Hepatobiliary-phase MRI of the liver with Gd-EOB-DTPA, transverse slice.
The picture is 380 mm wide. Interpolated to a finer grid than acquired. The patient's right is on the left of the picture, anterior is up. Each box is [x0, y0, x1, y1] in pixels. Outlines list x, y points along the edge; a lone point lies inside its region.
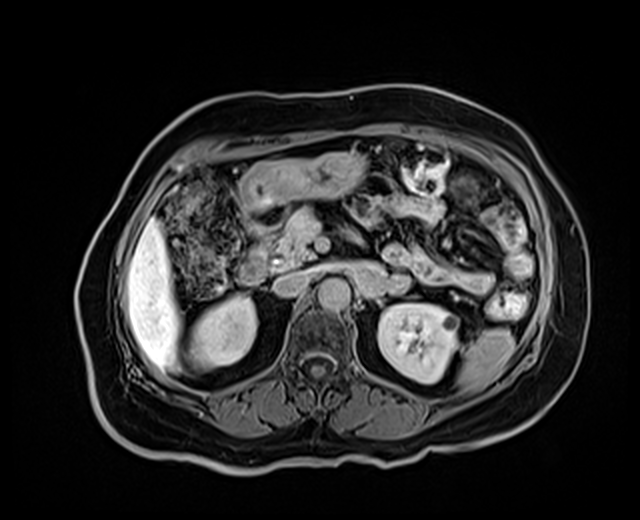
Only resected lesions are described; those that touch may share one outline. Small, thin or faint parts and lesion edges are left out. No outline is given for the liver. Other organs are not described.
The spleen lies at outline 496,332 501,332 509,338 511,351 495,364 485,379 477,383 462,383 460,376 464,373 468,352 477,346 484,336. The right paraspinal muscle group (erector spinae) lies at outline 268,382 281,382 288,402 298,392 311,392 311,411 300,413 299,419 289,425 270,425 267,433 259,435 230,433 214,419 210,411 214,402 241,400 244,394. The left paraspinal muscle group (erector spinae) occupies outline 354,386 379,390 400,404 417,406 425,412 425,421 419,429 407,435 385,439 366,437 355,429 338,431 332,425 332,410 324,407 326,394 341,394 344,400 349,400.